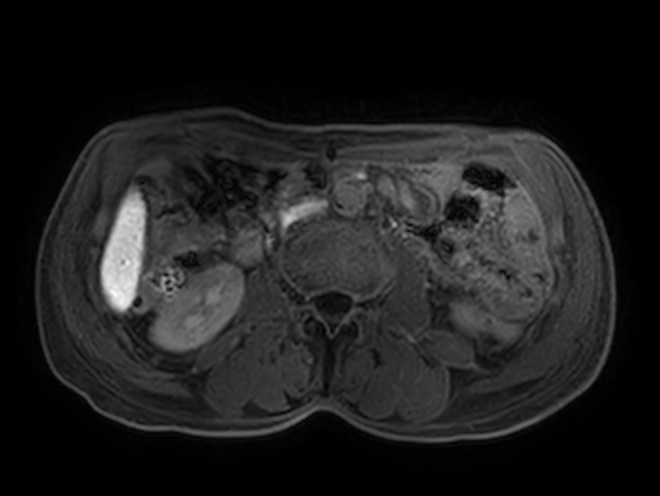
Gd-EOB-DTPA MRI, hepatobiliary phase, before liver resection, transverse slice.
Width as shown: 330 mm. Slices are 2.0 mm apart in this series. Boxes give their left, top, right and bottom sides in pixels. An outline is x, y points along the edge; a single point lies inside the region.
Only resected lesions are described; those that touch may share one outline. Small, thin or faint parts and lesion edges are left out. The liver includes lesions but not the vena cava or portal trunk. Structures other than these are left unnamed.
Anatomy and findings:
- Liver: outline (132, 194) (143, 206) (139, 269) (131, 301) (125, 307) (116, 307) (104, 289) (102, 264) (118, 214)
- Right paraspinal muscle group (erector spinae): outline (282, 320) (285, 335) (279, 355) (283, 358) (290, 344) (309, 352) (309, 381) (303, 393) (290, 395) (284, 387) (285, 411) (270, 411) (253, 399) (245, 402) (241, 413) (222, 409) (206, 393) (210, 372) (243, 350) (262, 326)
- Left paraspinal muscle group (erector spinae): outline (384, 346) (400, 356) (411, 348) (430, 368) (447, 374) (449, 397) (431, 419) (397, 411) (368, 413) (350, 395) (346, 378) (352, 360) (369, 350) (377, 370) (384, 363)
No resected lesion lies on this slice.